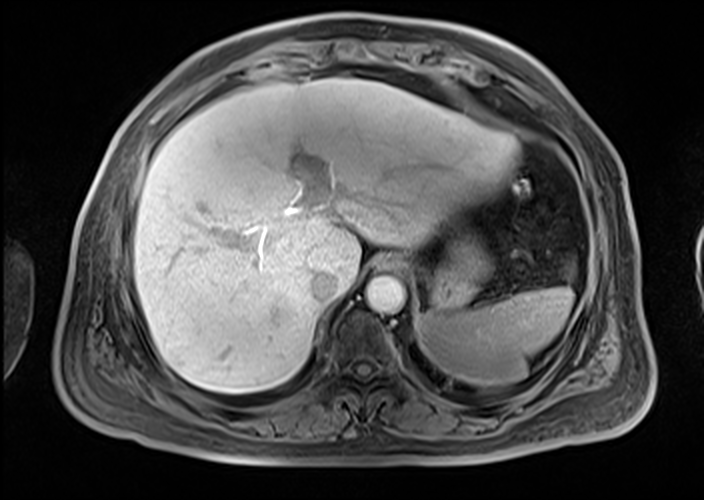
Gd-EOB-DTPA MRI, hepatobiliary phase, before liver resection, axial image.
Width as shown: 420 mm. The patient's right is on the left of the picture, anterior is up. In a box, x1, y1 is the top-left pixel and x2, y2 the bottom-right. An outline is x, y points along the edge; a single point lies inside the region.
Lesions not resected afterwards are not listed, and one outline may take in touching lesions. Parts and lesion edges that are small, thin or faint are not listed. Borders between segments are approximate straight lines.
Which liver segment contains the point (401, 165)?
Segment II.
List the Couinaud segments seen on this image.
Segments I, II, IV, VII and VIII.
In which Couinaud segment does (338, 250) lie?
Segment I.
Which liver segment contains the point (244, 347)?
Segment VII.